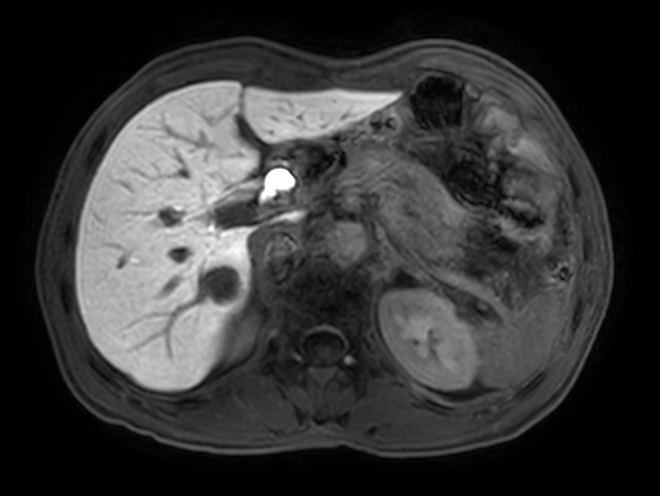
Hepatobiliary-phase MRI of the liver with Gd-EOB-DTPA, axial slice.
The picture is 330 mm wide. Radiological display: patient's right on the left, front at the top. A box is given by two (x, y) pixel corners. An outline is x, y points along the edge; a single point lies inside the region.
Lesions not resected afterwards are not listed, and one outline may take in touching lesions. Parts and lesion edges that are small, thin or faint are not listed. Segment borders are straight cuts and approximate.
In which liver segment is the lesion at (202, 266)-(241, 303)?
S6.
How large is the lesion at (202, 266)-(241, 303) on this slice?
About 21 mm.
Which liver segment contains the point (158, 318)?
S6.
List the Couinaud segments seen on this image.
S3, S4, S5 and S6.